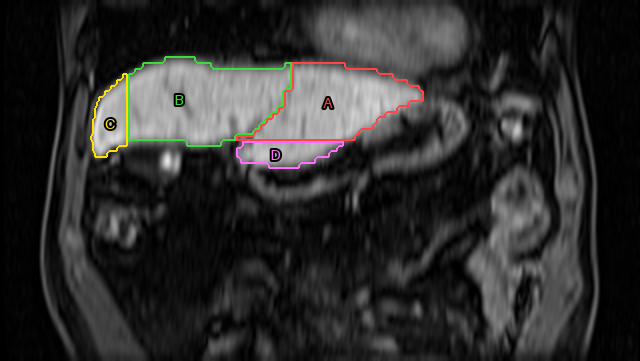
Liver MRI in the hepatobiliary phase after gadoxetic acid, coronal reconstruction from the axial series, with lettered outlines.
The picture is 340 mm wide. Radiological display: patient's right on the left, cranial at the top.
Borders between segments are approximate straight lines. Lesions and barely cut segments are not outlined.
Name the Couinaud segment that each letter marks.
A: S2
B: S4
C: S8
D: S3